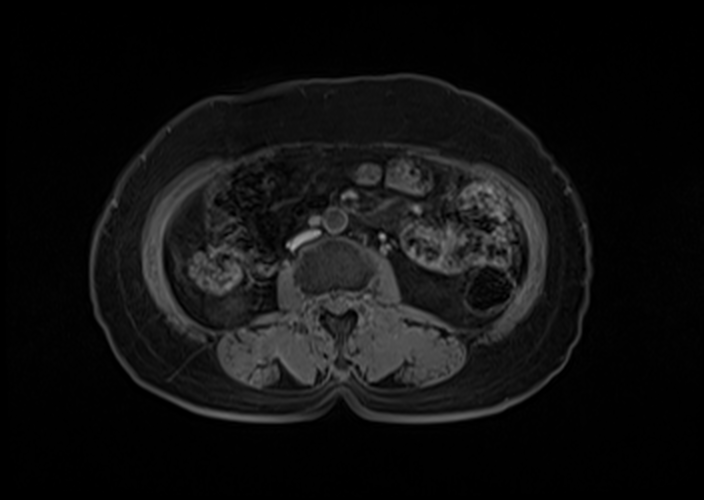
Hepatobiliary-phase MRI of the liver with Gd-EOB-DTPA, transverse slice.
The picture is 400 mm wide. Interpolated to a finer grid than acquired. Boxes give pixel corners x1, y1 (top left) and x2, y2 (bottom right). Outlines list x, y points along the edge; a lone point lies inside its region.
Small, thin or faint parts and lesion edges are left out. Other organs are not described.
The right paraspinal musculature lies at x1=222 y1=326 x2=333 y2=385. The left paraspinal musculature occupies x1=352 y1=314 x2=463 y2=385.